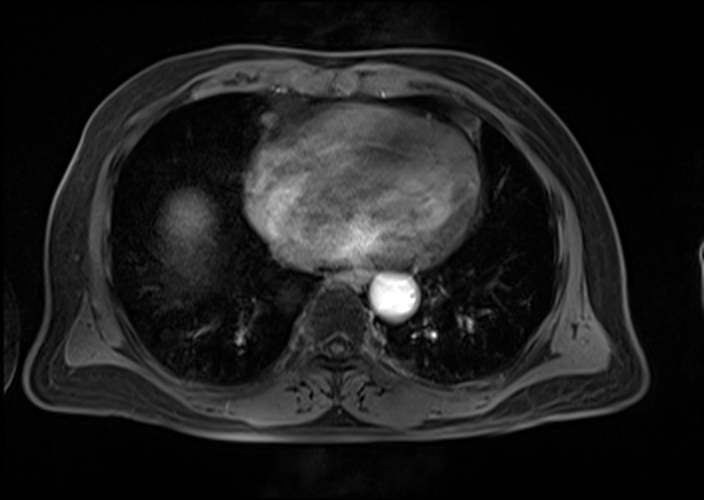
Hepatobiliary-phase MRI of the liver with Gd-EOB-DTPA, transverse slice.
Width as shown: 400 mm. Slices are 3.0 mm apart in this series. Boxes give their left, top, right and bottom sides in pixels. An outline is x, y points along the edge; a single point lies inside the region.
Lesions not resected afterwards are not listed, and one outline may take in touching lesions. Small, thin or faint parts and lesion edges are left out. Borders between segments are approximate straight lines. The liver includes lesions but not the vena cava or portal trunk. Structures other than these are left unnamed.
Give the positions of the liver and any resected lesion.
The liver is seen at outline (182, 198) (191, 198) (211, 212) (213, 243) (195, 257) (174, 265) (164, 249) (162, 232) (170, 208).
No resected lesion lies on this slice.